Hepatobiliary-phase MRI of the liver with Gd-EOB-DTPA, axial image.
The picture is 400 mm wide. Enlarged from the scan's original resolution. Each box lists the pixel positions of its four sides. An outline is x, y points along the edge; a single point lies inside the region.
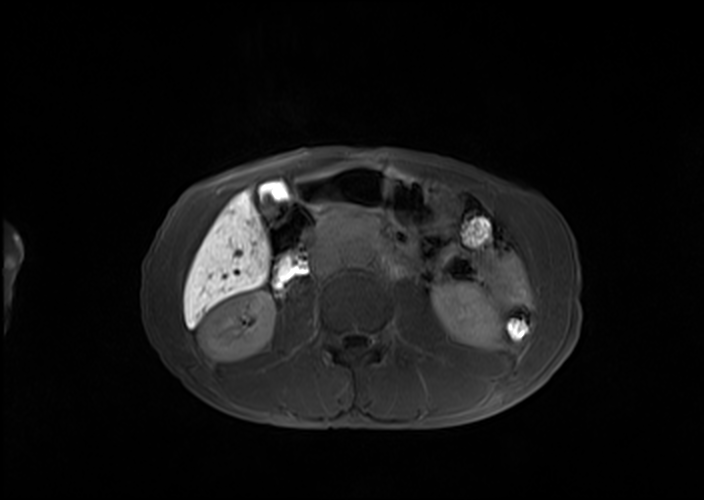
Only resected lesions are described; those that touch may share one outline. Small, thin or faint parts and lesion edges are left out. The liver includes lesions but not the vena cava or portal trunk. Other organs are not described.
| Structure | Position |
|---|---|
| liver | left=184, top=192, right=271, bottom=327 |
| right paraspinal muscle group | left=222, top=350, right=349, bottom=417 |
| left paraspinal muscle group | left=360, top=346, right=487, bottom=419 |